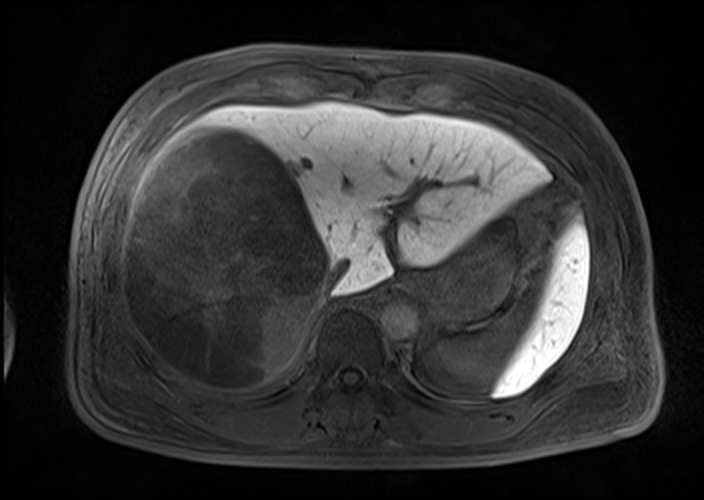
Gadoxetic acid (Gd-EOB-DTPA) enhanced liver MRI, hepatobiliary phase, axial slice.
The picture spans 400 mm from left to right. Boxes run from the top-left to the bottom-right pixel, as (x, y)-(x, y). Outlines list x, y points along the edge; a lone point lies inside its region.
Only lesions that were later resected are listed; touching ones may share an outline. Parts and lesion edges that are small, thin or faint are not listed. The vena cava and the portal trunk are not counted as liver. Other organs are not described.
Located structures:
- Liver: outline (320, 102) (481, 120) (515, 136) (553, 179) (441, 261) (416, 267) (398, 251) (400, 224) (428, 188) (450, 187) (416, 177) (383, 204) (391, 277) (332, 295) (350, 267) (336, 261) (285, 373) (249, 393) (194, 387) (146, 347) (124, 309) (122, 230) (138, 180) (168, 138) (214, 108) and outline (576, 210) (583, 214) (589, 242) (589, 283) (583, 319) (571, 345) (527, 391) (494, 399) (490, 397) (494, 380) (528, 331) (540, 301) (540, 290) (546, 285) (552, 263) (552, 244) (568, 227)
- Spleen: outline (512, 316) (519, 316) (525, 322) (525, 331) (509, 346) (505, 363) (489, 383) (460, 385) (444, 371) (436, 357) (436, 344) (493, 330)
- Lesion: outline (200, 128) (229, 128) (247, 134) (291, 164) (299, 176) (309, 211) (331, 250) (333, 277) (309, 320) (301, 353) (285, 373) (249, 393) (222, 393) (182, 381) (146, 347) (122, 297) (122, 242) (136, 200) (160, 158) (180, 138); longest diameter 154 mm here; hypointense relative to the liver